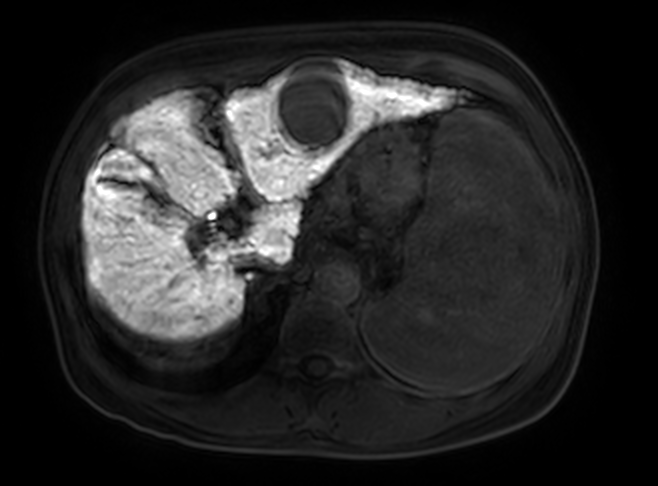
Preoperative liver MRI, hepatobiliary phase (gadoxetate), axial slice.
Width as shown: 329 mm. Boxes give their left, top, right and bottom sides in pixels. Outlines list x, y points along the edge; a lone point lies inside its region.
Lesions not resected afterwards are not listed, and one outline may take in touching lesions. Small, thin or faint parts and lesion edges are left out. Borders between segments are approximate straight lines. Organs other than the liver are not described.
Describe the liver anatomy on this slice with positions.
Couinaud segment I is seen at outline (282, 200) (305, 204) (287, 265) (278, 265) (263, 253) (248, 251) (246, 243) (250, 243) (256, 216) (266, 206). Couinaud segment III lies at outline (306, 60) (345, 60) (366, 72) (455, 88) (475, 105) (373, 129) (362, 127) (351, 147) (301, 195) (272, 199) (250, 183) (224, 108) (236, 90) (261, 88) (276, 74). Couinaud segment IV is seen at outline (170, 94) (195, 98) (195, 133) (231, 170) (233, 189) (223, 209) (126, 141) (132, 116) (142, 106). Couinaud segment V occupies outline (88, 190) (104, 204) (142, 220) (181, 220) (187, 234) (185, 249) (196, 254) (233, 246) (242, 240) (247, 251) (236, 251) (229, 259) (198, 259) (90, 279) (86, 269) and outline (126, 142) (167, 170) (172, 176) (181, 180) (186, 186) (195, 190) (200, 196) (209, 200) (221, 211) (206, 219) (166, 197) (164, 182) (158, 170) (145, 157) (137, 153) (130, 153). Couinaud segment VI lies at outline (198, 260) (229, 262) (243, 280) (245, 299) (237, 319) (227, 329) (193, 341) (154, 341) (132, 333) (116, 319) (104, 296) (90, 281). Liver lesion: outline (314, 60) (325, 60) (339, 68) (349, 100) (345, 131) (327, 145) (310, 145) (290, 137) (280, 113) (280, 86) (294, 70), located in Couinaud segment III, 44 mm across on this slice, darker than the surrounding parenchyma.